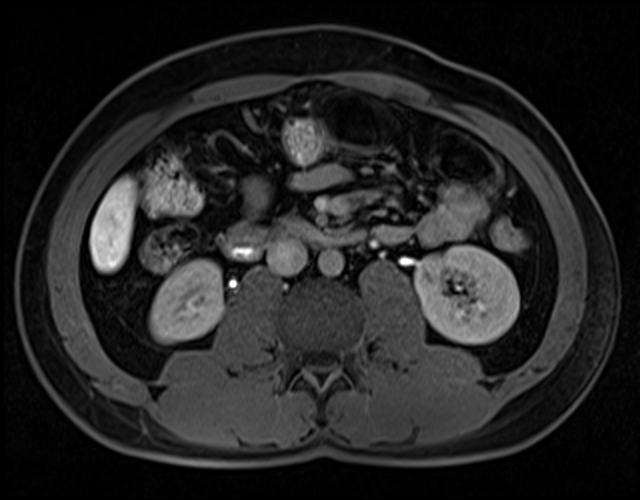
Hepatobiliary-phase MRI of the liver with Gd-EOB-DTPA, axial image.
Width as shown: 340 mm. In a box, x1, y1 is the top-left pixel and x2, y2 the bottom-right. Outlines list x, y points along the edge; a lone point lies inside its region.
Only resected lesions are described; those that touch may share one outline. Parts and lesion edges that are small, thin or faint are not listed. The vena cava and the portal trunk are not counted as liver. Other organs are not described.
The liver occupies x1=90 y1=180 x2=133 y2=269. The right back muscle group (paraspinal) is seen at x1=158 y1=382 x2=309 y2=445. The left back muscle group (paraspinal) occupies x1=332 y1=372 x2=491 y2=443.
No resected lesion lies on this slice.